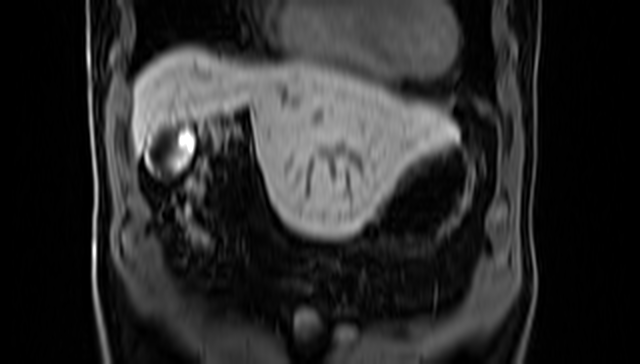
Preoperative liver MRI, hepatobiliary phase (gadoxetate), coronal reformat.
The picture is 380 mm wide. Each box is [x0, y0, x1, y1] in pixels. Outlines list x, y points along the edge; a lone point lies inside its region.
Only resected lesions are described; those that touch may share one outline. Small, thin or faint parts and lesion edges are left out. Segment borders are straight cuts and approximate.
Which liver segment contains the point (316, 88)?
Segment 2.
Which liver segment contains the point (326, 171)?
Segment 3.
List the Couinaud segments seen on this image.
Segments 2, 3 and 4.